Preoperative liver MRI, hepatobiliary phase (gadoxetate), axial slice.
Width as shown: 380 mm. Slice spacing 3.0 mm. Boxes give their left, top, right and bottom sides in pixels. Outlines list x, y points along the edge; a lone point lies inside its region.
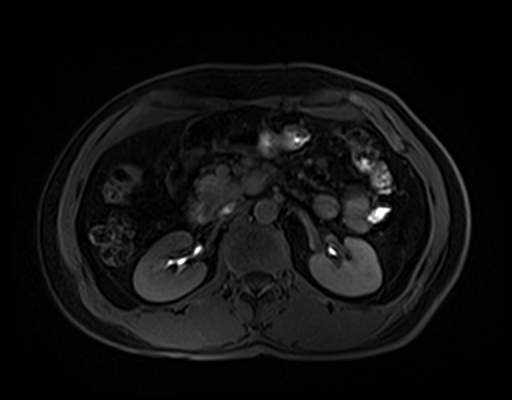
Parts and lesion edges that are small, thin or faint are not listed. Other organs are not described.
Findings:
- Right paraspinal musculature: outline (212, 294) (227, 298) (230, 306) (235, 306) (238, 300) (253, 306) (255, 319) (243, 328) (243, 337) (236, 337) (223, 345) (164, 345) (152, 339) (136, 323) (144, 314) (152, 312) (169, 312) (174, 316) (185, 314) (188, 306)
- Left paraspinal musculature: outline (296, 296) (319, 300) (330, 314) (340, 310) (377, 312) (379, 323) (373, 331) (347, 347) (288, 347) (266, 335) (272, 326) (264, 323) (264, 312) (270, 304) (277, 302) (281, 313) (285, 314)